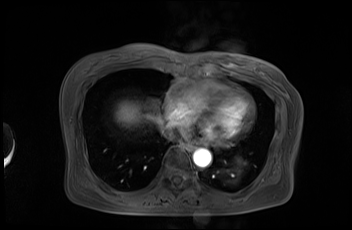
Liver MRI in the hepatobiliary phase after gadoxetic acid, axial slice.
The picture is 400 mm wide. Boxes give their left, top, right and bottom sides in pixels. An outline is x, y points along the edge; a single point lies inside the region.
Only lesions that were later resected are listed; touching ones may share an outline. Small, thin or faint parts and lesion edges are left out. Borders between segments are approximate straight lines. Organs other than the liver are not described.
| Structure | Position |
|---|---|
| Couinaud segment VIII | left=116, top=101, right=141, bottom=126 |
This slice passes through no resected lesion.